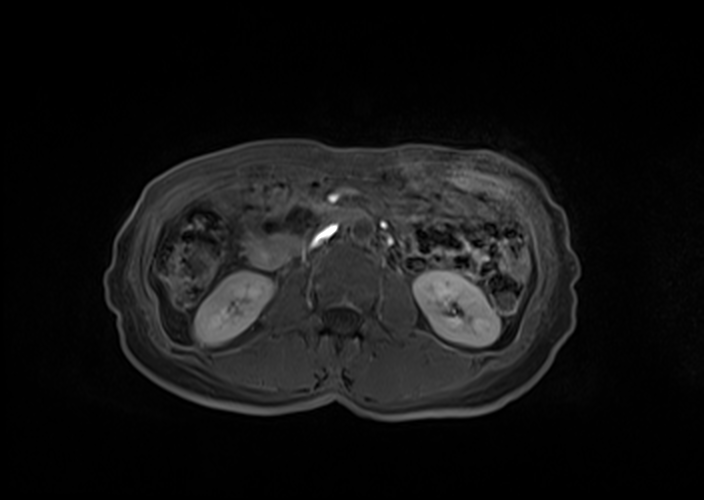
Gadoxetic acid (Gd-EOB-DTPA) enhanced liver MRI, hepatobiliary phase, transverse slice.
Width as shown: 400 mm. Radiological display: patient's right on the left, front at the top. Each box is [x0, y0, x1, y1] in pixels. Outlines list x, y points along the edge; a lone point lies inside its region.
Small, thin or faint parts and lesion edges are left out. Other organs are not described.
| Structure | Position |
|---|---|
| right back muscle group (paraspinal) | (288, 363) |
| left back muscle group (paraspinal) | (389, 371) |